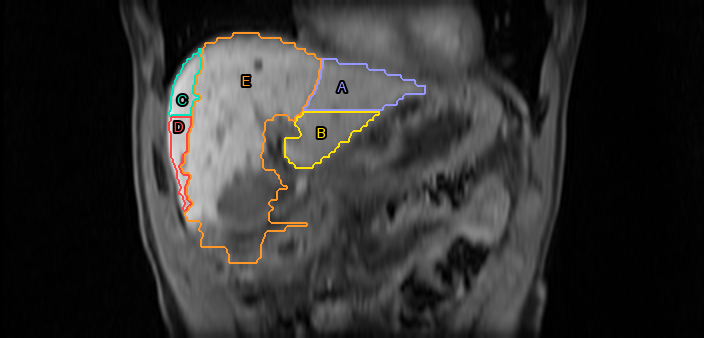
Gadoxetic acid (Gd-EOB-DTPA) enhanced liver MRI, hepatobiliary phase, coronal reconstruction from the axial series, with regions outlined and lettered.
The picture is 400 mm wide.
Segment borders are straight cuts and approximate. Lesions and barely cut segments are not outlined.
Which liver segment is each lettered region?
A: segment 2
B: segment 3
C: segment 8
D: segment 5
E: segment 4